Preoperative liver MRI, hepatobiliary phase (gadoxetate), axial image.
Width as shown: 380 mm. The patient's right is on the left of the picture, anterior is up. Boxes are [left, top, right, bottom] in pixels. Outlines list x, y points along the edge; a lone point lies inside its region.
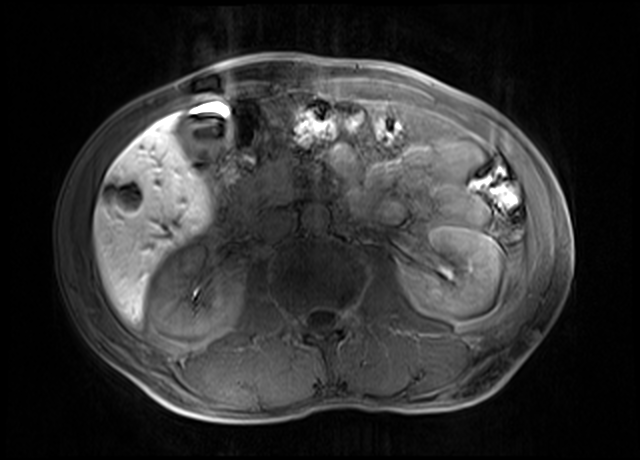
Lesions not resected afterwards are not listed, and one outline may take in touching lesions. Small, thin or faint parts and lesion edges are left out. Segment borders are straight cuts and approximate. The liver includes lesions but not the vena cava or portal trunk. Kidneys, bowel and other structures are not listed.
The liver occupies outline 174,112 179,114 179,119 171,126 171,137 189,171 205,190 205,221 203,229 195,237 180,243 155,262 145,282 141,315 130,319 120,311 102,277 96,249 96,220 100,217 96,215 96,206 104,178 120,154 146,130. Right paraspinal muscle group (erector spinae): outline 264,346 309,352 313,356 317,375 307,384 305,395 281,403 234,405 221,399 210,399 196,391 188,379 186,360 190,356 253,356. The left paraspinal muscle group (erector spinae) lies at outline 362,334 445,336 467,346 467,365 451,381 431,391 356,393 350,391 338,375 336,352. The liver lesion lies at outline 108,180 113,180 118,186 130,180 137,182 143,197 141,207 133,215 125,219 108,217 108,210 102,203 102,190, lying in segment V, 28 mm across on this slice.